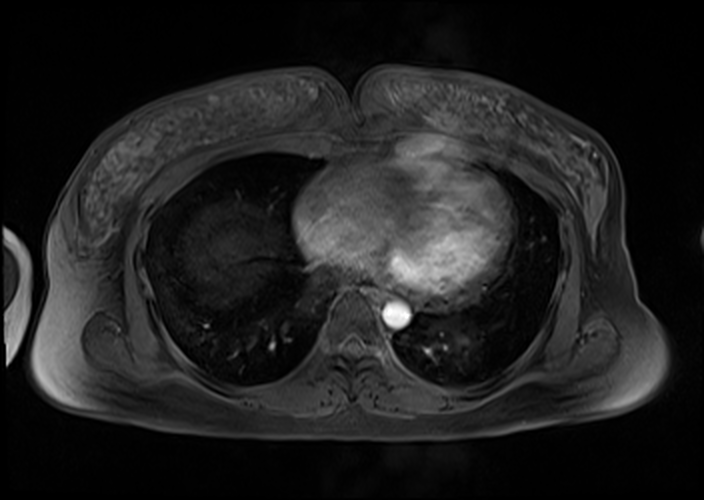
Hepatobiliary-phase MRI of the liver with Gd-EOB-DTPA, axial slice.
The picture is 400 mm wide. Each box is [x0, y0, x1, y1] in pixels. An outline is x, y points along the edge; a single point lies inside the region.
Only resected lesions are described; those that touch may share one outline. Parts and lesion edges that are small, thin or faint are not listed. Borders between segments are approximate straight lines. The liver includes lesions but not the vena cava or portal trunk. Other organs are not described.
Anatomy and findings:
- Liver: (227, 251)
This slice passes through no resected lesion.